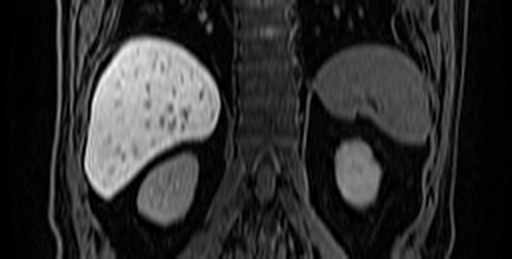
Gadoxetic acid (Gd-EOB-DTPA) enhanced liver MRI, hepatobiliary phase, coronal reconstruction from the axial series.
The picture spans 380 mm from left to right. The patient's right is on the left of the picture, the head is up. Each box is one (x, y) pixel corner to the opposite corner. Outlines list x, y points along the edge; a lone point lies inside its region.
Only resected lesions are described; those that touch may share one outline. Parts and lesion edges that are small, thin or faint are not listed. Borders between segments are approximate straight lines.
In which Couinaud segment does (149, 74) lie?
Couinaud segment VII.
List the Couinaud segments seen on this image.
Couinaud segments VI and VII.
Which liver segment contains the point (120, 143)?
Couinaud segment VI.